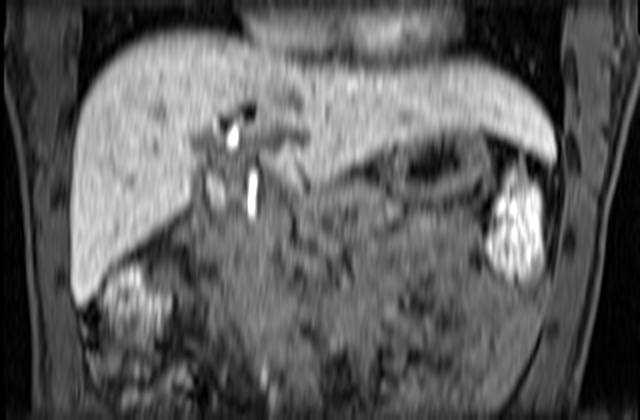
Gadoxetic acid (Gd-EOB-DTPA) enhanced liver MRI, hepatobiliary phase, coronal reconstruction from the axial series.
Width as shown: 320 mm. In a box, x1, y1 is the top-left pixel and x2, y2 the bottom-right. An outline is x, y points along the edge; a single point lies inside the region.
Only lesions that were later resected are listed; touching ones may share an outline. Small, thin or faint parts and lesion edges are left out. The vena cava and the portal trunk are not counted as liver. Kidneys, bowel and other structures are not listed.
The liver is seen at outline 177,28 226,35 297,70 486,63 529,92 553,134 555,159 490,125 447,125 385,139 330,181 293,188 264,155 285,140 300,147 304,134 255,132 249,97 239,106 240,125 221,118 216,132 191,134 189,201 111,258 95,292 77,300 72,183 82,106 125,49.
No lesion that was later resected is cut by this slice.